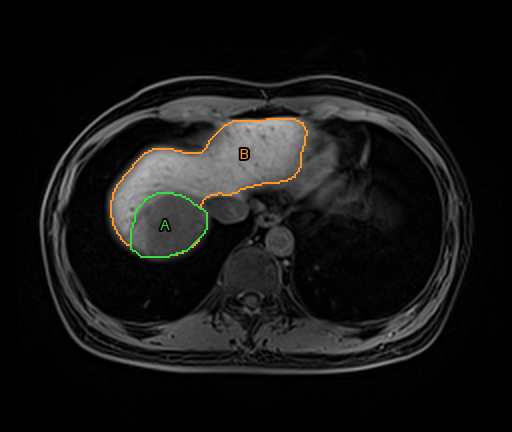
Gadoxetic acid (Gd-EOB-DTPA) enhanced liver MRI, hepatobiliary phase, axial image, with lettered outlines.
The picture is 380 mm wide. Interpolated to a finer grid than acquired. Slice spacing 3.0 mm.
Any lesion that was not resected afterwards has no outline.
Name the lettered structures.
A: focal liver lesion (later resected)
B: liver